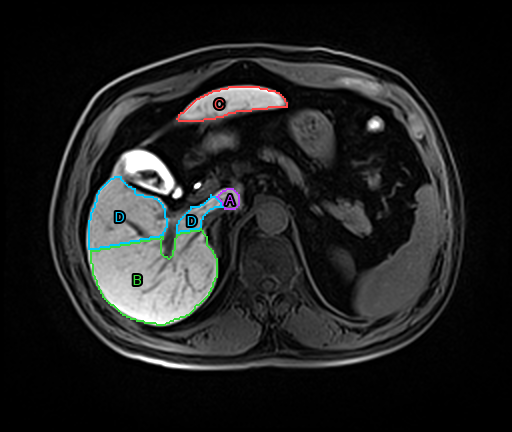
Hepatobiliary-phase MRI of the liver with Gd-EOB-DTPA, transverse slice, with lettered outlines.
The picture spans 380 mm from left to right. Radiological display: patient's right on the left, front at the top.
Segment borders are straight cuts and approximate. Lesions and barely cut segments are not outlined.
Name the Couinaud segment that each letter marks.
A: segment I (caudate lobe)
B: segment VI (right posterior section, inferior)
C: segment III (left lateral section, inferior)
D: segment V (right anterior section, inferior)